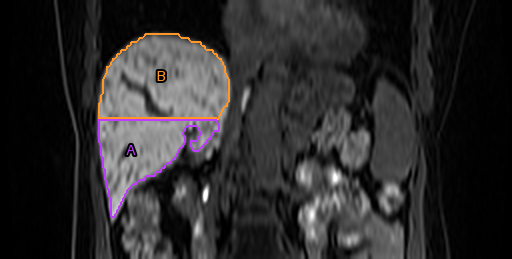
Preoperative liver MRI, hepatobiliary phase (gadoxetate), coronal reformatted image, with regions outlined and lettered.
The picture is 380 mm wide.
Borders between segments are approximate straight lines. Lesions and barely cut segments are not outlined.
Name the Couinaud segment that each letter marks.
A: segment V
B: segment VIII